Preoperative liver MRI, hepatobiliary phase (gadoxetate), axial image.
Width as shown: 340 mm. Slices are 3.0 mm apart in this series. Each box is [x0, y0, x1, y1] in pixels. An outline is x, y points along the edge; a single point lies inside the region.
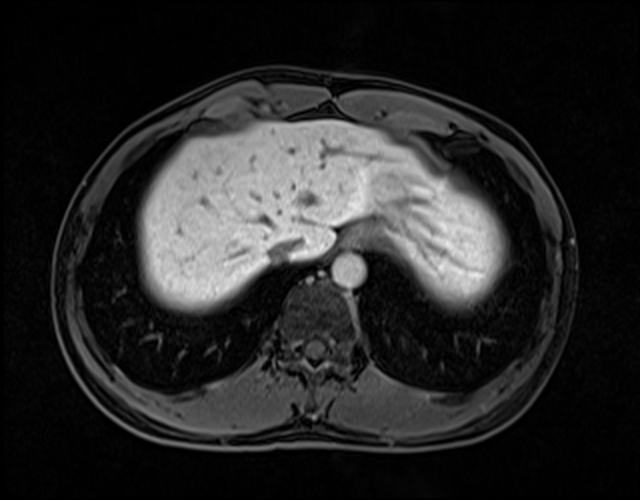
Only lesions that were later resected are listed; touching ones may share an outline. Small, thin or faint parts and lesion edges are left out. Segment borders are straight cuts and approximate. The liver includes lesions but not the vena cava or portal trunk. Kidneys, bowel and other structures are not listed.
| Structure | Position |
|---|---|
| liver | [142, 120, 503, 307] |
No resected lesion lies on this slice.